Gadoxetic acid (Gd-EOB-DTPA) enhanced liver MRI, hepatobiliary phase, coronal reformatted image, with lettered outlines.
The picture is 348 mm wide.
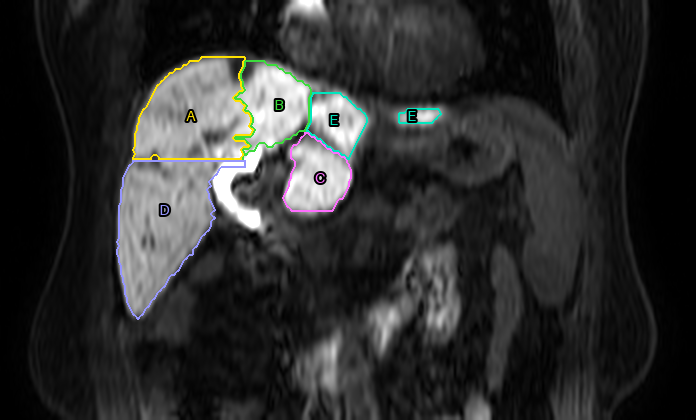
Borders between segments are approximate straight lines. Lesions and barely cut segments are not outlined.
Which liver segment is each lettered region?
A: segment VIII
B: segment IV
C: segment I
D: segment V
E: segment II